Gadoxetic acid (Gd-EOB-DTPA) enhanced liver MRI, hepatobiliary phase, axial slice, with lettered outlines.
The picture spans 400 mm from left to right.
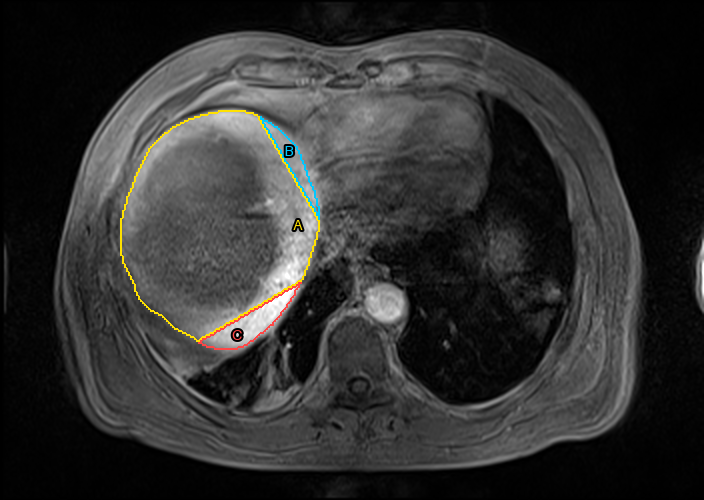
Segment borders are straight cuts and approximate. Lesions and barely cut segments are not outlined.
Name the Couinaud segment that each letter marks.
A: S8
B: S4
C: S7